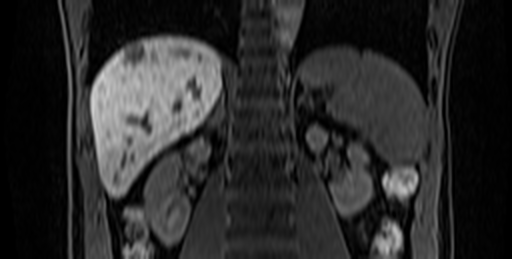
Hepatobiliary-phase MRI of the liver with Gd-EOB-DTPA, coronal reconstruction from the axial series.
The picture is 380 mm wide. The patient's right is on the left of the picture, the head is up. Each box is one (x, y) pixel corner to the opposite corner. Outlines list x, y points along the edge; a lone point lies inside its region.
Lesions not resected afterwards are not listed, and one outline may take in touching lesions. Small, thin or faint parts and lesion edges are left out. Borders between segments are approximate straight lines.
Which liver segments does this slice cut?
Couinaud segments VI and VII.
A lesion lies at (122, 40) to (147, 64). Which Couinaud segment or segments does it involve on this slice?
Couinaud segment VII.
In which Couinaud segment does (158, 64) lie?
Couinaud segment VII.
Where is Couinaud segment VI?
Outline 92,93 217,95 209,112 193,128 189,128 186,133 180,133 174,141 158,149 135,175 125,193 114,197 112,193 108,193 100,176 90,108.
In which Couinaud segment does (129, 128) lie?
Couinaud segment VI.
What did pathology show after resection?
Hepatocellular carcinoma.